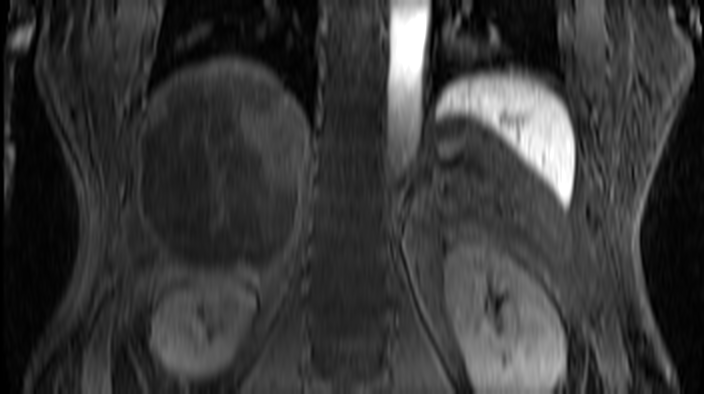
Hepatobiliary-phase MRI of the liver with Gd-EOB-DTPA, coronal reconstruction from the axial series.
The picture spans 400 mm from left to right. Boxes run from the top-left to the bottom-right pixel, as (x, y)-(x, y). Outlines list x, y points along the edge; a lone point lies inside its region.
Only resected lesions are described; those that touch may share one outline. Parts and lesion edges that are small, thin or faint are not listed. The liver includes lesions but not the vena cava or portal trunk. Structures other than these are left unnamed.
The liver occupies outline (219, 55) (242, 55) (267, 74) (278, 74) (279, 84) (305, 112) (309, 164) (301, 226) (287, 263) (256, 282) (169, 282) (170, 270) (138, 263) (144, 257) (142, 229) (132, 213) (138, 207) (138, 130) (157, 86) (193, 62) (216, 62) and outline (471, 74) (536, 74) (543, 86) (548, 86) (563, 100) (573, 118) (577, 155) (573, 195) (568, 208) (552, 195) (550, 186) (538, 177) (538, 173) (531, 171) (520, 155) (506, 146) (502, 136) (495, 134) (492, 128) (483, 128) (476, 116) (461, 116) (458, 110) (449, 110) (446, 116) (436, 115) (442, 93) (457, 80) (468, 80). Spleen: outline (463, 172) (468, 172) (471, 179) (477, 180) (477, 189) (473, 192) (470, 202) (463, 202) (458, 195) (458, 180) (462, 177) and outline (504, 155) (520, 160) (521, 170) (567, 210) (563, 220) (570, 264) (553, 264) (528, 229) (506, 213) (498, 186) (484, 183) (492, 177) (492, 165) (468, 164). The liver lesion occupies outline (183, 74) (260, 74) (307, 118) (299, 226) (287, 257) (270, 276) (173, 276) (174, 260) (154, 250) (150, 223) (136, 213) (138, 167) (152, 106) (172, 90) (168, 81), measuring 125 mm on this slice.